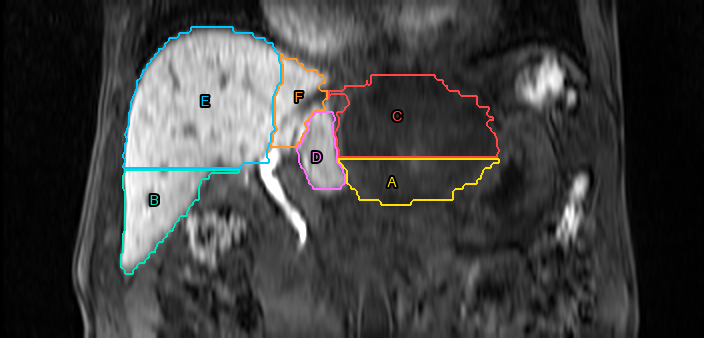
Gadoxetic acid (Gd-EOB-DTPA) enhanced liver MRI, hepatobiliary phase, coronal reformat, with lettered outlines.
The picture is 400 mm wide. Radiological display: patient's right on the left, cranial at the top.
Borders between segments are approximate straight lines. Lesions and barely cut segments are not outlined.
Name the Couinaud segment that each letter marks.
A: segment 3
B: segment 5
C: segment 2
D: segment 1
E: segment 8
F: segment 4